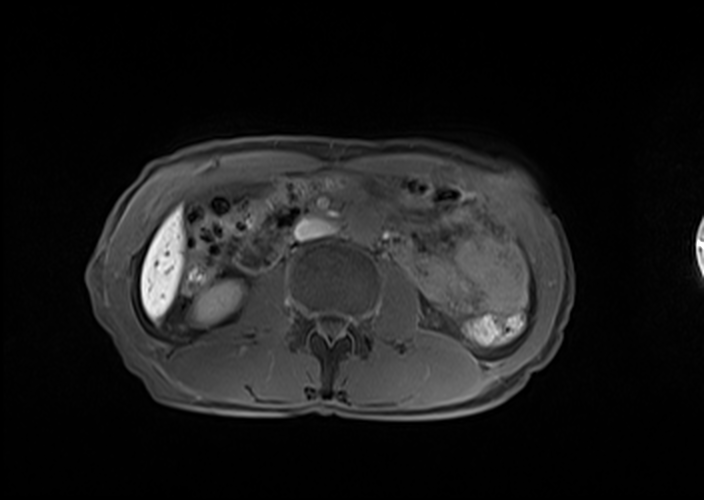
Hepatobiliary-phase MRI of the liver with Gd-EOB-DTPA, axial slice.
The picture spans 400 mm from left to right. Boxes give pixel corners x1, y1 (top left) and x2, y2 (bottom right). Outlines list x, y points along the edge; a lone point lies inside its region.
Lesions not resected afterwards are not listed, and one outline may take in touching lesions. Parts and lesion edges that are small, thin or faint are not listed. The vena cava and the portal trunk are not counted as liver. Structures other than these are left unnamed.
Liver: outline 178,204 181,204 183,210 185,228 181,277 165,313 157,319 150,319 142,305 140,289 144,258 150,251 150,242 160,224. The right paraspinal musculature is seen at outline 268,338 288,350 307,348 317,356 319,373 315,374 313,385 303,390 301,399 266,401 261,395 252,397 251,401 226,399 194,385 180,371 178,360 182,354 208,346 243,348. The left paraspinal musculature lies at outline 372,352 389,352 396,356 461,354 473,364 475,381 461,397 443,403 418,403 413,399 393,403 350,401 342,389 342,380 338,379 338,366 342,365 340,358 346,354 365,358.
This slice passes through no resected lesion.